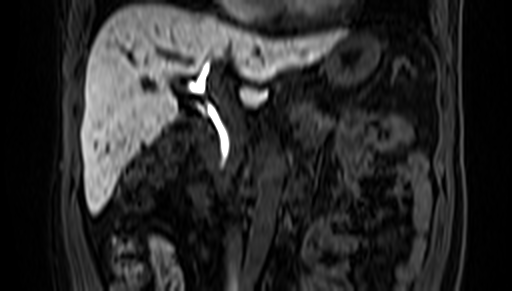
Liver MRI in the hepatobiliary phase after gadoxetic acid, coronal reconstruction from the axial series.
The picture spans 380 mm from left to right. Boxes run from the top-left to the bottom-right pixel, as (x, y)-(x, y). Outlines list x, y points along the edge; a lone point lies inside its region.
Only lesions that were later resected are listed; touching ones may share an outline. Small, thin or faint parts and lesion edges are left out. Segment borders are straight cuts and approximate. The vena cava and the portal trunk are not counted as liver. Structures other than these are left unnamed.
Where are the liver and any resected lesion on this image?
The liver is seen at outline (134, 0) (163, 0) (193, 16) (212, 16) (220, 24) (254, 32) (264, 40) (333, 32) (335, 28) (342, 28) (345, 35) (308, 64) (286, 64) (266, 80) (243, 76) (231, 52) (204, 60) (194, 72) (143, 80) (143, 87) (151, 93) (173, 98) (177, 116) (144, 149) (127, 158) (105, 200) (92, 213) (82, 152) (88, 57) (102, 25) and box (240, 85)-(267, 104). The hepatic lesion occupies (140, 141)-(145, 149), lying in S5, measuring 7 mm on this slice, hypointense relative to the liver.